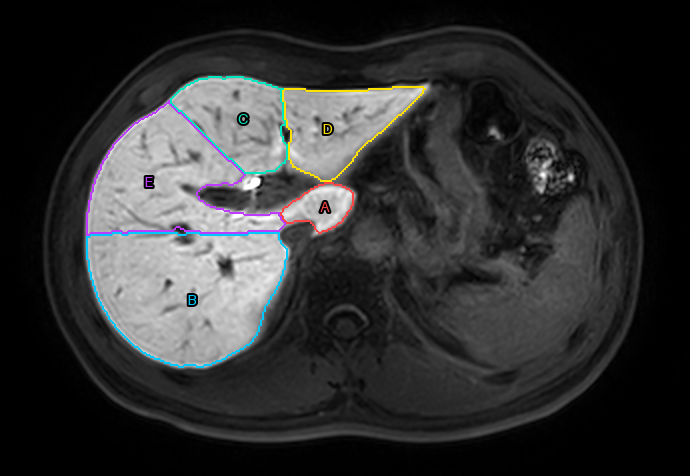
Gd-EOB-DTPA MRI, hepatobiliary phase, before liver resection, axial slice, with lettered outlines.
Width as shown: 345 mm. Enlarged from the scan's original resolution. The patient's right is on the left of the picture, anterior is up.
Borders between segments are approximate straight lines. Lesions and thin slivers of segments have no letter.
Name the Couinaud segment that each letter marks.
A: segment 1
B: segment 6
C: segment 4
D: segment 3
E: segment 5